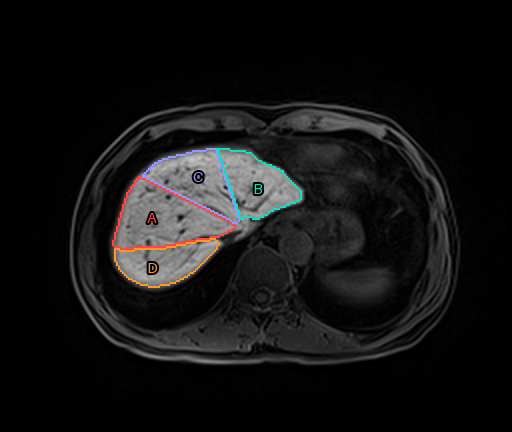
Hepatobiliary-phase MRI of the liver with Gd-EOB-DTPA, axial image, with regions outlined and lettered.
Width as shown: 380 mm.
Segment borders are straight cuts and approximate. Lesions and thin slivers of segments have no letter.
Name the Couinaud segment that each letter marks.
A: segment VIII
B: segment II
C: segment IV
D: segment VII